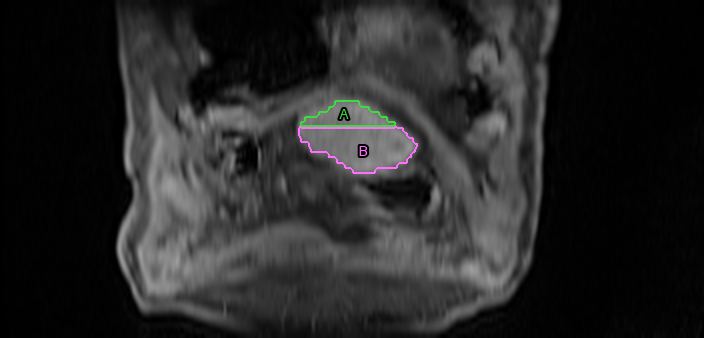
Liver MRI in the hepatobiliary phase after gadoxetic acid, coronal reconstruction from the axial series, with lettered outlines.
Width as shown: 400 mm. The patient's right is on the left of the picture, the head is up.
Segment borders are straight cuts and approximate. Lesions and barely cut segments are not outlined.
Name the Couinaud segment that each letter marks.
A: Couinaud segment II
B: Couinaud segment III